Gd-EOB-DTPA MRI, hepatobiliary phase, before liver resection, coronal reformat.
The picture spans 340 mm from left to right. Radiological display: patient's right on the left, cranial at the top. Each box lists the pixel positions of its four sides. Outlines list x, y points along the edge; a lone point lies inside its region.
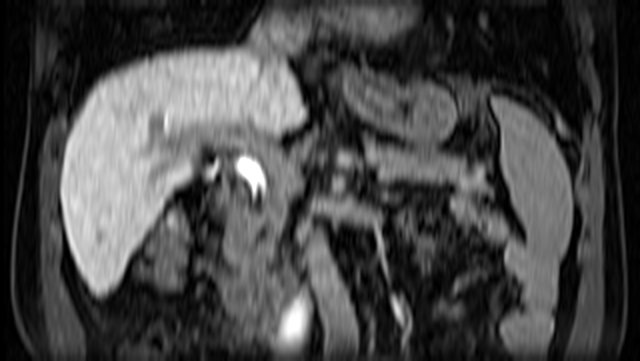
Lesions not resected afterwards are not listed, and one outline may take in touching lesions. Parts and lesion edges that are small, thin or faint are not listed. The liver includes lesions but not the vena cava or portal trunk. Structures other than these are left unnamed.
{"liver": "outline (185, 45) (250, 51) (263, 79) (273, 62) (286, 62) (305, 117) (296, 129) (280, 134) (255, 129) (246, 117) (242, 123) (199, 129) (195, 150) (185, 153) (191, 159) (189, 179) (165, 198) (127, 255) (115, 286) (93, 292) (74, 258) (60, 195) (76, 119) (90, 91) (109, 73)", "spleen": "left=494, top=102, right=571, bottom=264"}
This slice passes through no resected lesion.